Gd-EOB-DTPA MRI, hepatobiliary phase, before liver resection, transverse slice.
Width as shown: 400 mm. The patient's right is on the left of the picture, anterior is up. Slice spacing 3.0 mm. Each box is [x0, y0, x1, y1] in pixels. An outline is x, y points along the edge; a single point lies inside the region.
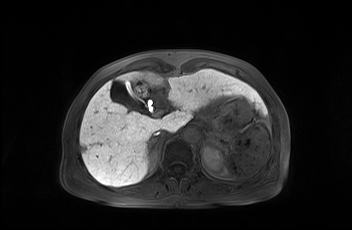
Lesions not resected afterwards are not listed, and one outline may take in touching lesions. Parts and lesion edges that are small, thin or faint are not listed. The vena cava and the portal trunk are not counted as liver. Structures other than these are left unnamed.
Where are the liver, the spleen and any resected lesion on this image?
The liver is seen at outline 200,69 214,69 245,82 259,95 267,113 245,96 214,97 191,108 191,118 175,131 157,127 151,133 146,140 147,168 139,181 124,186 98,181 80,149 81,121 94,95 111,80 113,102 159,119 182,109 168,98 168,79 and outline 134,71 155,73 161,76 165,80 165,81 160,86 150,86 144,81 117,80 118,76 130,72 133,72. The spleen is seen at outline 257,127 262,127 268,135 268,144 264,160 254,172 247,174 246,176 236,176 229,169 228,156 232,151 234,142 246,131 250,132. The lesion is seen at outline 81,145 85,145 86,146 86,149 84,152 82,152 80,149 80,146, 10 mm across on this slice, hypointense to the surrounding liver.